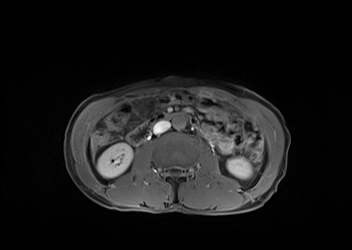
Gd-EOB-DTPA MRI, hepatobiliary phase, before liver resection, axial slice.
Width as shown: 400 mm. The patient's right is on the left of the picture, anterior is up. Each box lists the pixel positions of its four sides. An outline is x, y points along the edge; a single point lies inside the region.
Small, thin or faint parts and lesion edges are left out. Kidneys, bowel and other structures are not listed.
The right paraspinal musculature lies at (155, 195). The left paraspinal musculature occupies outline (193, 181) (200, 181) (208, 188) (213, 187) (236, 192) (242, 198) (237, 204) (227, 207) (215, 206) (200, 208) (187, 206) (179, 201) (179, 189) (182, 185).